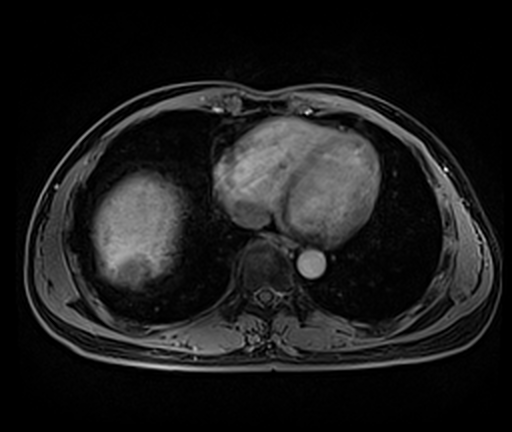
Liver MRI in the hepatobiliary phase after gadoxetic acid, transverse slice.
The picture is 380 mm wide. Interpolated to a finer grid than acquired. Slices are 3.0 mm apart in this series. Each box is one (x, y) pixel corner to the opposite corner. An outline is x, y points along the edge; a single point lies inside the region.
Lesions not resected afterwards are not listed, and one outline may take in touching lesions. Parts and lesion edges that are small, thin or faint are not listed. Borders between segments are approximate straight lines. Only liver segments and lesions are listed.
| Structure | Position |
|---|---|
| segment VII (right posterior section, superior) | (133, 272) |
| segment VIII (right anterior section, superior) | (141, 214) |
| hepatic lesion | (110, 254) to (151, 287); in segment VII; measuring 33 mm on this slice; darker than the surrounding parenchyma |